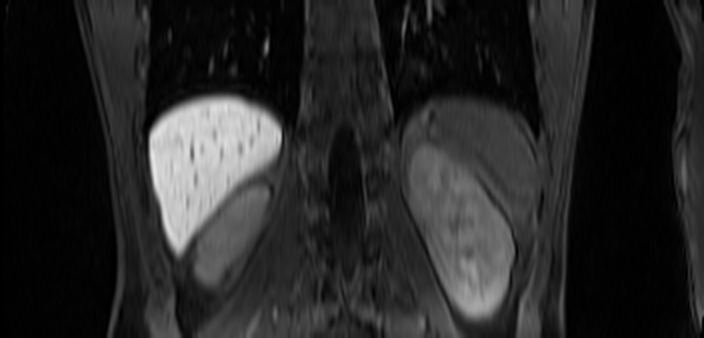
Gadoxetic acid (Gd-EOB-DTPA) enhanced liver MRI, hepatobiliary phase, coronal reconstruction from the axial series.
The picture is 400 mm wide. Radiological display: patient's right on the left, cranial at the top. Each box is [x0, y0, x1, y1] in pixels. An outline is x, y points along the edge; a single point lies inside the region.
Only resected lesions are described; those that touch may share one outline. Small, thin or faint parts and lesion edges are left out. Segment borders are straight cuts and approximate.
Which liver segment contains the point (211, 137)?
Couinaud segment VII.
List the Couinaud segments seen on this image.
Couinaud segments VI and VII.
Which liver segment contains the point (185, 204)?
Couinaud segment VI.